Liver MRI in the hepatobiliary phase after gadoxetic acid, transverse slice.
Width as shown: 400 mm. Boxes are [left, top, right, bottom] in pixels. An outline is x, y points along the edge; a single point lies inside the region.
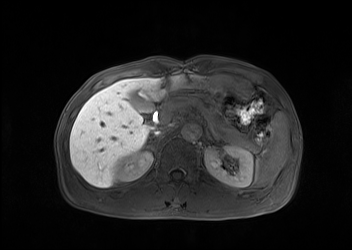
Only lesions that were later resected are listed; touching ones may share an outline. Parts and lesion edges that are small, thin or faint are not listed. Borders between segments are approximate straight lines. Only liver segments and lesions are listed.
{"segment III (left lateral section, inferior)": "[168, 73, 187, 91]", "segment IV (left medial section)": "[115, 77, 165, 101]", "segment V (right anterior section, inferior)": "outline 112,84 114,84 119,89 129,105 142,117 142,123 149,128 149,132 145,137 125,132 115,127 113,128 78,113 82,106 93,95", "segment VI (right posterior section, inferior)": "outline 78,114 113,129 115,128 125,133 144,137 145,139 145,142 139,150 119,160 110,187 98,187 88,183 71,163 70,134"}
This slice passes through no resected lesion.